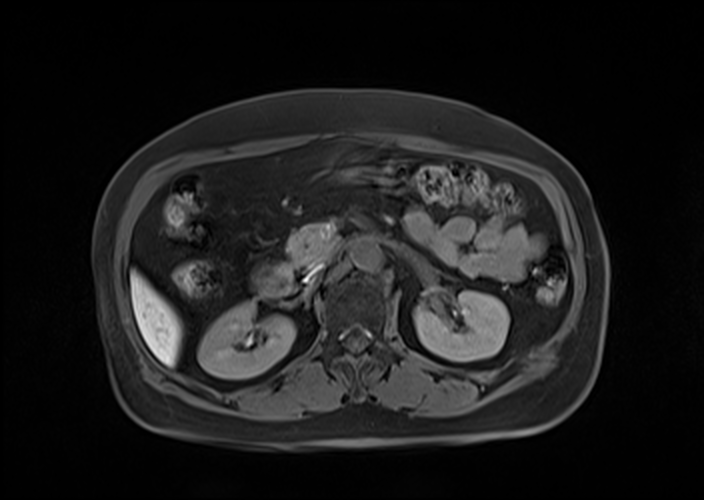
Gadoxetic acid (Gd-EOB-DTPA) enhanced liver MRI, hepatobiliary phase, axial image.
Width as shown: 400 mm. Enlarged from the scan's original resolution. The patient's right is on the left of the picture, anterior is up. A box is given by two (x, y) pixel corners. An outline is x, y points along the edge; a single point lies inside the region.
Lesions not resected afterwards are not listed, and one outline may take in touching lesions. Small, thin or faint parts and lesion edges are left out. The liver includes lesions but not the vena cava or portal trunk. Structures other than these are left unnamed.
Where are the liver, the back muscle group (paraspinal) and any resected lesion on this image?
The liver occupies outline (132, 274) (137, 274) (153, 290) (179, 326) (173, 363) (164, 363) (150, 349) (140, 331) (132, 305). Right back muscle group (paraspinal): outline (302, 366) (311, 366) (314, 370) (341, 368) (349, 376) (349, 389) (341, 407) (304, 409) (299, 417) (244, 411) (238, 407) (238, 400) (244, 396) (287, 390) (288, 376). Left back muscle group (paraspinal): outline (400, 366) (425, 372) (432, 384) (467, 382) (473, 388) (471, 401) (439, 417) (418, 415) (411, 407) (386, 409) (386, 406) (366, 389) (364, 372) (381, 368) (389, 374) (390, 370) (397, 370).
No resected lesion lies on this slice.